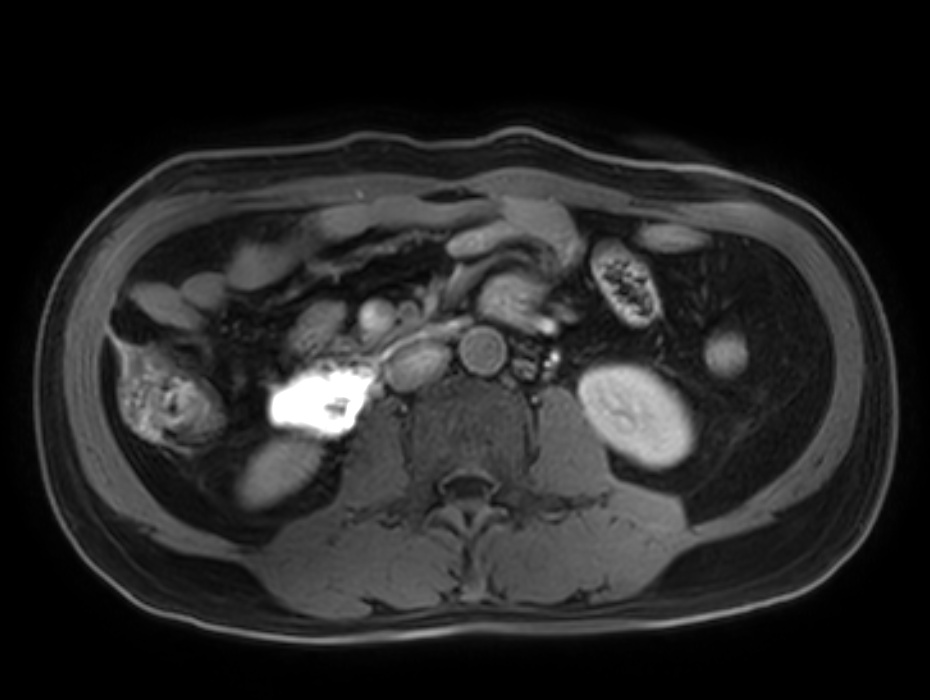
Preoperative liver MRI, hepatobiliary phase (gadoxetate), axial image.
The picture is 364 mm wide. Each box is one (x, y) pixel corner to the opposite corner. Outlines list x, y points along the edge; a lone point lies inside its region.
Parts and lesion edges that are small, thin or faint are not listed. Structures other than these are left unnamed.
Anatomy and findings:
- Right back muscle group (paraspinal): outline 342,507 356,520 369,518 413,532 451,530 461,548 454,587 433,608 422,610 368,600 371,611 365,617 324,618 281,600 262,571 268,550 292,528
- Left back muscle group (paraspinal): outline 594,505 678,536 682,545 647,584 616,597 594,599 575,588 555,604 519,603 491,584 480,546 494,525 513,523 516,518 564,522